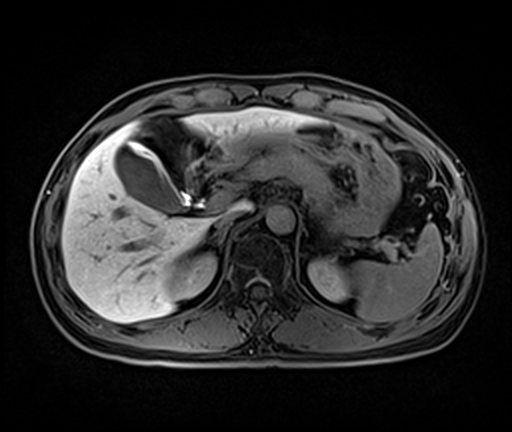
Hepatobiliary-phase MRI of the liver with Gd-EOB-DTPA, transverse slice.
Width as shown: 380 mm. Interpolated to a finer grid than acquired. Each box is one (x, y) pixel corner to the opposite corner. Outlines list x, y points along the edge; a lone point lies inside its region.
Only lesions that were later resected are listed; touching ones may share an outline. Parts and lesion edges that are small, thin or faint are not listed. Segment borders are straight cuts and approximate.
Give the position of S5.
Outline 100,144 113,152 113,169 128,196 168,218 207,218 209,225 205,231 201,235 177,241 66,265 62,249 62,226 70,188 82,162.
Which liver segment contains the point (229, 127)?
S3.
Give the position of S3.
Outline 246,108 285,110 294,114 309,116 315,121 298,125 289,131 270,131 269,133 246,135 229,145 220,143 215,135 204,133 186,123 186,118 194,114 239,112.
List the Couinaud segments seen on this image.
S3, S4, S5 and S6.
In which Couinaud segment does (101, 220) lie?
S5.